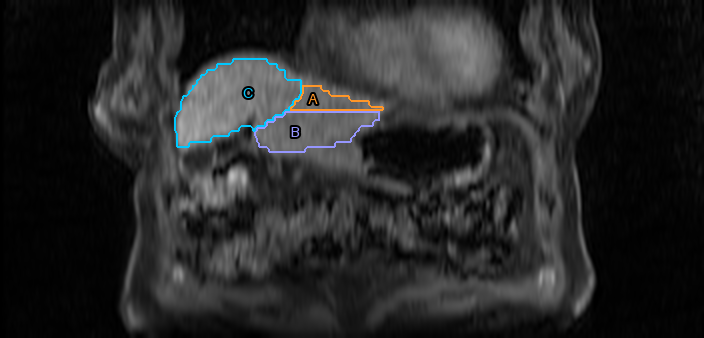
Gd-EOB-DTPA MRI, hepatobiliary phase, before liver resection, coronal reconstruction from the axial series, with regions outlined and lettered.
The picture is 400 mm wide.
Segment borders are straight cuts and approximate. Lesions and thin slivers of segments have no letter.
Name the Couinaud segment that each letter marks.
A: segment II
B: segment III
C: segment IV